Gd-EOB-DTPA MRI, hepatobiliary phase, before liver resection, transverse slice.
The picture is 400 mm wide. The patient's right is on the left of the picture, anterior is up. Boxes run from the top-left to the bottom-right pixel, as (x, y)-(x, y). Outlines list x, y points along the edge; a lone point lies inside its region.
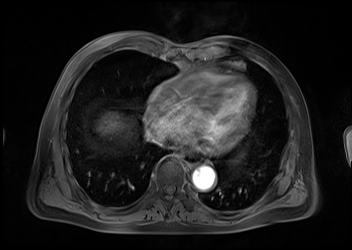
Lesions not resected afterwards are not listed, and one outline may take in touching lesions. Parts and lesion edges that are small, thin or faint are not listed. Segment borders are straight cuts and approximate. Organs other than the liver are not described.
Anatomy and findings:
- Segment 8: (110, 124)